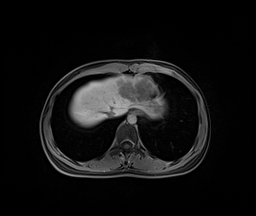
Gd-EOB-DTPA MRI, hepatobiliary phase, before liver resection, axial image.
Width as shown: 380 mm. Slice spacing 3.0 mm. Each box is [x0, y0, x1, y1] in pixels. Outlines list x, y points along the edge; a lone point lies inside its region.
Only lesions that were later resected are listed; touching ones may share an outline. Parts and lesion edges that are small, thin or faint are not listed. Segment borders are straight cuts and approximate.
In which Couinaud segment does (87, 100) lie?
Couinaud segment VIII.
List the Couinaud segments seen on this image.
Couinaud segments I, II, IV, VII and VIII.
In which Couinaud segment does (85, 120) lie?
Couinaud segment VII.
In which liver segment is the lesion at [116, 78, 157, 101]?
Couinaud segment II.
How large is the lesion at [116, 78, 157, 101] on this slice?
About 66 mm.
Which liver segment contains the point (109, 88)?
Couinaud segment IV.